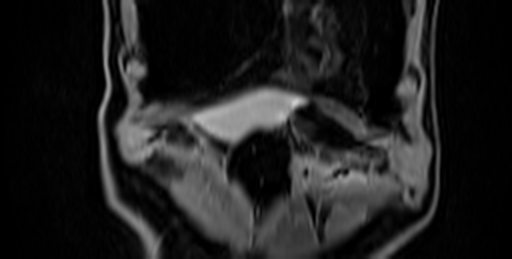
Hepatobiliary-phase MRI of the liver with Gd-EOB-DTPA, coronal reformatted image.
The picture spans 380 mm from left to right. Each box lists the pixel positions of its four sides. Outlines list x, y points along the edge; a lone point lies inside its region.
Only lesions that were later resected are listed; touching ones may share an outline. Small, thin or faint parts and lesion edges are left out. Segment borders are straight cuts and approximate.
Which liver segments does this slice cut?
Segments II and III.
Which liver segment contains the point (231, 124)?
Segment III.